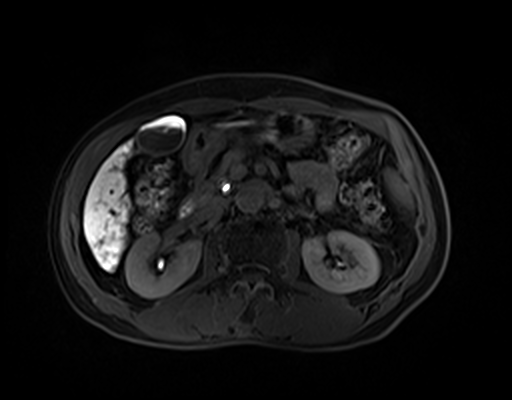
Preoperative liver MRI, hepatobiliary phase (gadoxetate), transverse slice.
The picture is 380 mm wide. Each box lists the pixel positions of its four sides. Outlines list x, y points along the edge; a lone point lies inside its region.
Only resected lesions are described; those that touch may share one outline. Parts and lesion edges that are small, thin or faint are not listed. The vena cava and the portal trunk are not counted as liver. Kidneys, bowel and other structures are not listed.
The liver lies at left=84, top=144, right=129, bottom=269. The spleen occupies outline (386, 168) (389, 168) (392, 172) (395, 172) (401, 178) (401, 181) (407, 186) (407, 189) (411, 194) (411, 199) (413, 200) (411, 205) (404, 205) (392, 193) (390, 184) (384, 177) (384, 170). The right back muscle group (paraspinal) lies at left=138, top=292, right=245, bottom=337. The left back muscle group (paraspinal) is seen at left=256, top=292, right=365, bottom=339.